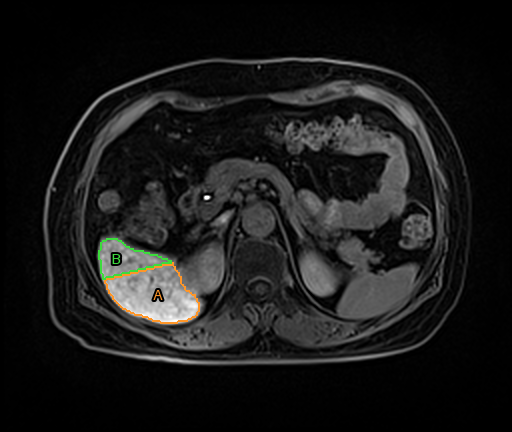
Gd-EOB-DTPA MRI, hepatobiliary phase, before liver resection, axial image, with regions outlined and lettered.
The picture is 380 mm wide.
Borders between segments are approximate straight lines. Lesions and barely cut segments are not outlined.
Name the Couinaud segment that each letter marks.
A: segment 6
B: segment 5